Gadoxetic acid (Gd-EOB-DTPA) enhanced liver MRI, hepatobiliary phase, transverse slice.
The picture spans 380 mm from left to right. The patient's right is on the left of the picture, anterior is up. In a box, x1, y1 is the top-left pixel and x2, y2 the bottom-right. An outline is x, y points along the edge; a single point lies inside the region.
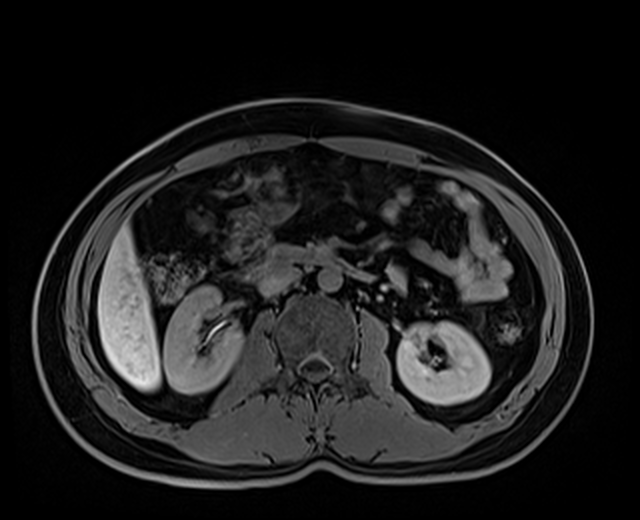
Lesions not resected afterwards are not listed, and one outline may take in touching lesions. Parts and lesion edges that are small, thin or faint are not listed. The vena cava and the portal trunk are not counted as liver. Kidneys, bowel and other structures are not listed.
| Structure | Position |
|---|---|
| liver | outline 124,226 131,236 133,259 145,290 157,348 159,381 149,389 136,387 112,365 100,335 98,292 102,272 112,242 |
| right paraspinal musculature | outline 252,398 275,400 282,408 287,408 299,398 309,408 309,435 305,438 309,447 299,459 220,463 200,459 178,443 178,438 188,430 235,412 |
| left paraspinal musculature | outline 338,394 342,400 350,402 381,400 382,404 406,416 451,430 459,438 459,445 441,455 401,461 374,461 342,455 330,443 336,436 330,433 322,419 324,400 |
This slice passes through no resected lesion.